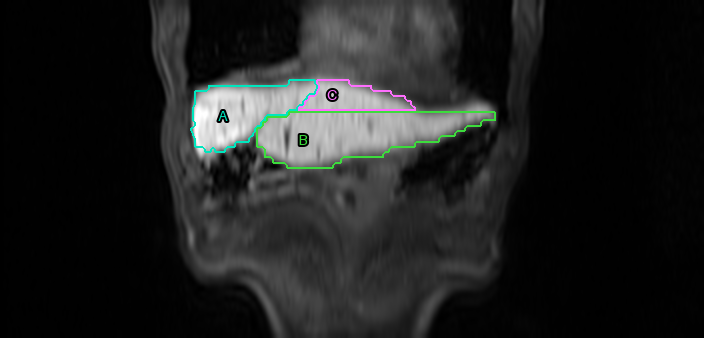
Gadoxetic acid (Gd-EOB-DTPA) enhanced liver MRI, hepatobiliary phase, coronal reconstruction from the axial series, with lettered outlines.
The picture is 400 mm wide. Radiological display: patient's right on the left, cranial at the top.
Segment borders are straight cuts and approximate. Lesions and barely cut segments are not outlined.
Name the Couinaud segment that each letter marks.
A: S4
B: S3
C: S2